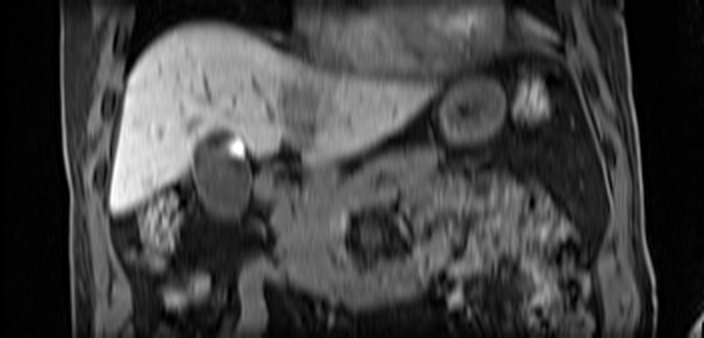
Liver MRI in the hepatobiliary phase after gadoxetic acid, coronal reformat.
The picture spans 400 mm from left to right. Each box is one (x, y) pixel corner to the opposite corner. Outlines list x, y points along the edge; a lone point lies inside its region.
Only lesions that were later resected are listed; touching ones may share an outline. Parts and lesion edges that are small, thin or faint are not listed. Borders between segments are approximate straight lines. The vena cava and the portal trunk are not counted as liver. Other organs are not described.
The liver lies at outline 195,21 248,32 294,58 303,74 396,79 433,93 400,131 334,163 301,163 300,149 313,142 280,142 271,157 248,157 240,136 203,136 188,173 113,216 114,154 134,64 153,42. Liver lesion: (278, 85) to (321, 136), in S4, measuring 32 mm on this slice, hypointense relative to the liver.